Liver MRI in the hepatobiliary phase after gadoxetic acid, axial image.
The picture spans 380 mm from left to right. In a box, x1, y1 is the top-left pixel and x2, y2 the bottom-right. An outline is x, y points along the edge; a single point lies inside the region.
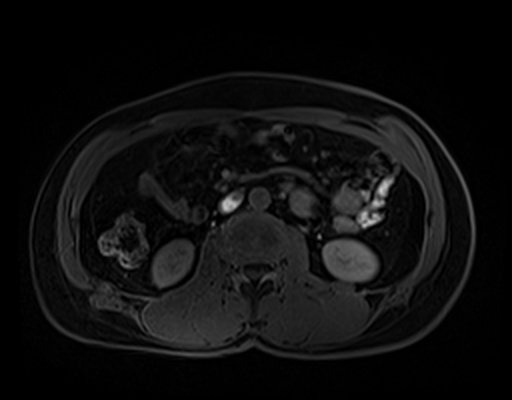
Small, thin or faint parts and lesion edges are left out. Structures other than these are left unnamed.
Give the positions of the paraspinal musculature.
The right paraspinal musculature occupies outline 210,294 219,294 224,304 230,294 247,300 251,313 241,320 237,333 217,343 201,335 201,343 178,343 156,339 146,331 142,312 152,302 170,296 189,296 192,302 199,302. Left paraspinal musculature: outline 272,292 282,302 288,292 297,292 318,304 330,296 359,296 369,306 367,321 347,339 302,345 312,333 310,329 299,341 278,343 260,331 266,322 258,315 258,304.